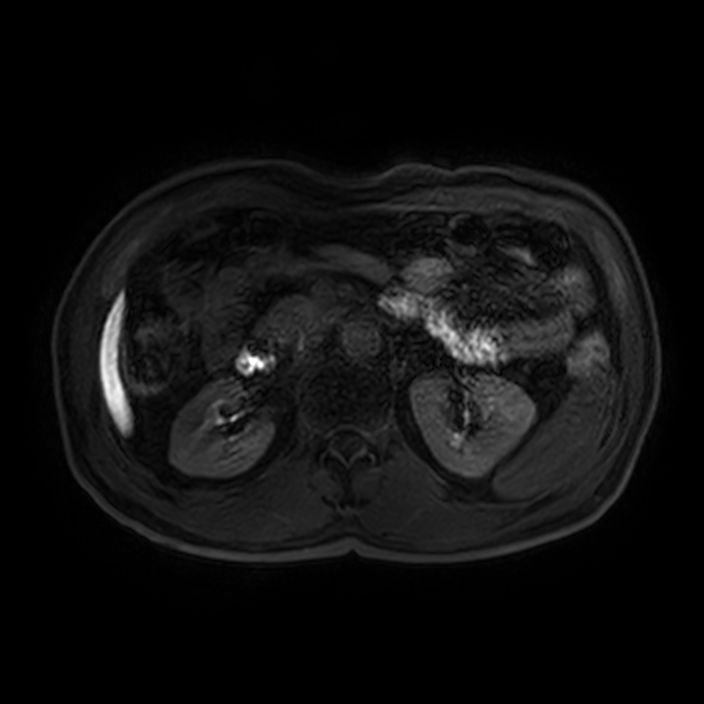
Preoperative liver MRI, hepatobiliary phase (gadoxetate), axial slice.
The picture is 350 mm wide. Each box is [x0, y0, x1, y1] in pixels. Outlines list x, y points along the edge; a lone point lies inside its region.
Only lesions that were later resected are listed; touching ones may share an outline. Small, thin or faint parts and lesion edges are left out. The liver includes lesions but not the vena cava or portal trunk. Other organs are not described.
The liver occupies outline 122,294 125,299 117,324 115,371 129,412 127,429 120,429 112,415 102,377 104,330 116,298. Spleen: outline 578,394 595,394 599,400 599,443 585,452 583,461 565,479 556,479 553,485 542,487 529,497 506,497 500,493 496,480 518,461 524,446 550,418 555,418 556,412. The right back muscle group (paraspinal) lies at [202, 468, 339, 539]. The left back muscle group (paraspinal) is seen at [358, 464, 497, 539].